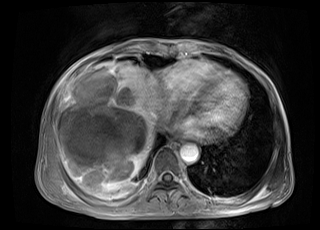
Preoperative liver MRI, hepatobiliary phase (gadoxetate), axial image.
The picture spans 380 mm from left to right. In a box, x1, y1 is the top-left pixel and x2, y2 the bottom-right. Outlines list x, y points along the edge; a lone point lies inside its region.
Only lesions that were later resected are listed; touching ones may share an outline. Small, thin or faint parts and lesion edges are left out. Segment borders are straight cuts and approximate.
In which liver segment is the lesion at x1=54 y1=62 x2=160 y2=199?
Couinaud segments VII and VIII.
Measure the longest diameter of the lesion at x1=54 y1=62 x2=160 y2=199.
About 167 mm.
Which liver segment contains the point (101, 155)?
Couinaud segment VII.
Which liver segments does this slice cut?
Couinaud segments VII and VIII.
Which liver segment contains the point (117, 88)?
Couinaud segment VIII.